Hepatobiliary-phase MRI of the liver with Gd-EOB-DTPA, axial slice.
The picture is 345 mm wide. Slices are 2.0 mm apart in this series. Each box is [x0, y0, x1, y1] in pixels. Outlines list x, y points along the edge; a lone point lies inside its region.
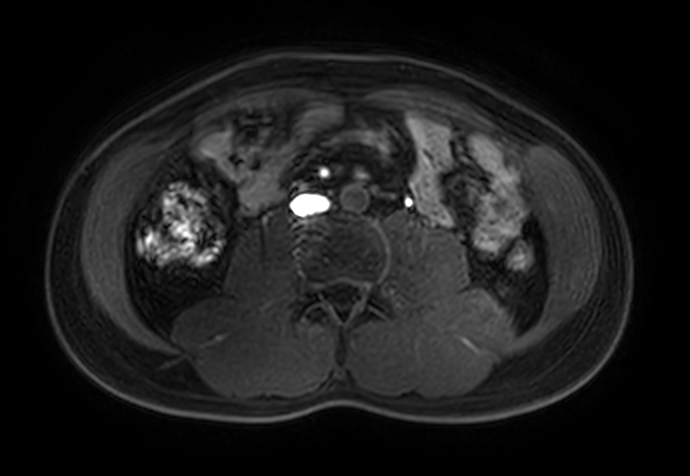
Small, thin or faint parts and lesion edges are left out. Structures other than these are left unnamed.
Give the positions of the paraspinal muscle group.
The right paraspinal muscle group is seen at outline 282,318 287,318 285,325 290,330 317,326 331,340 331,367 317,389 295,397 282,397 279,393 238,395 216,385 200,371 198,360 202,354. The left paraspinal muscle group occupies outline 400,320 433,324 471,342 491,360 487,379 471,391 441,399 426,399 417,391 395,395 370,393 356,385 354,372 360,353 354,345 356,330 368,324 397,324.